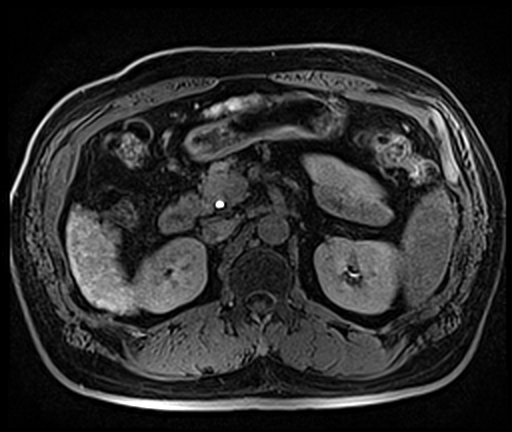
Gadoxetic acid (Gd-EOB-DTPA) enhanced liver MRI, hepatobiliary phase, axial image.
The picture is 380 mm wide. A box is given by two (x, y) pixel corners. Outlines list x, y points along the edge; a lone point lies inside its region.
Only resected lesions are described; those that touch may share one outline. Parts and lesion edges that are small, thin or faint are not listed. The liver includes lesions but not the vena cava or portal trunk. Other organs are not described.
The liver occupies outline (72, 212) (85, 214) (104, 232) (115, 236) (113, 261) (123, 283) (131, 290) (131, 309) (112, 311) (92, 303) (82, 293) (72, 271) (72, 260) (68, 253) (68, 220) and outline (232, 98) (239, 98) (240, 100) (243, 100) (243, 103) (239, 107) (236, 107) (235, 109) (230, 109) (229, 107) (222, 107) (217, 113) (208, 113) (210, 111) (210, 108) (213, 108) (214, 106) (219, 106) (220, 104) (225, 104) (228, 100) (231, 100). The spleen is seen at outline (436, 192) (439, 192) (449, 204) (451, 231) (447, 259) (431, 291) (425, 297) (414, 301) (408, 297) (406, 287) (406, 240) (414, 216) (424, 202). Right paraspinal musculature: outline (212, 316) (223, 322) (226, 336) (235, 336) (238, 328) (244, 326) (255, 332) (251, 351) (233, 369) (214, 373) (211, 367) (204, 367) (197, 375) (162, 375) (152, 373) (138, 363) (140, 348) (158, 332) (165, 330) (169, 336). Left paraspinal musculature: outline (308, 320) (341, 332) (346, 342) (350, 332) (377, 338) (385, 350) (383, 365) (355, 373) (334, 373) (313, 365) (292, 367) (277, 345) (273, 349) (268, 345) (266, 332) (283, 326) (291, 334) (300, 322).
This slice passes through no resected lesion.